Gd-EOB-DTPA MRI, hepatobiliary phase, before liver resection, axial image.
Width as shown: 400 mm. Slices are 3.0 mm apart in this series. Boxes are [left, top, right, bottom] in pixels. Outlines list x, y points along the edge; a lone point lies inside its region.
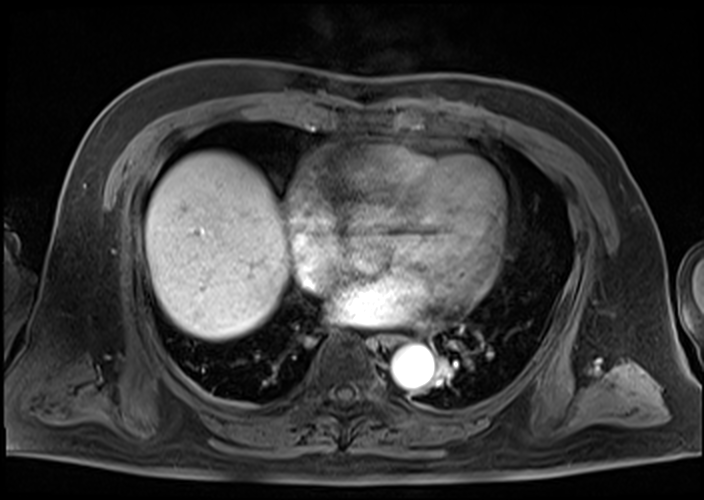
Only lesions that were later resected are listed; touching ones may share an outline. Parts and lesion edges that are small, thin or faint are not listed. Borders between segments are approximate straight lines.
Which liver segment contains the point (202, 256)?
Segment 8.
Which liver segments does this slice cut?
Segments 4, 7 and 8.
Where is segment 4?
Outline 198,152 231,154 245,162 267,184 277,208 279,235 170,177 170,168 174,164.
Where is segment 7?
Outline 272,302 273,305 255,325 237,335 218,337 217,339 196,337 184,331 164,313 185,314 186,312 237,308 238,306 271,304.